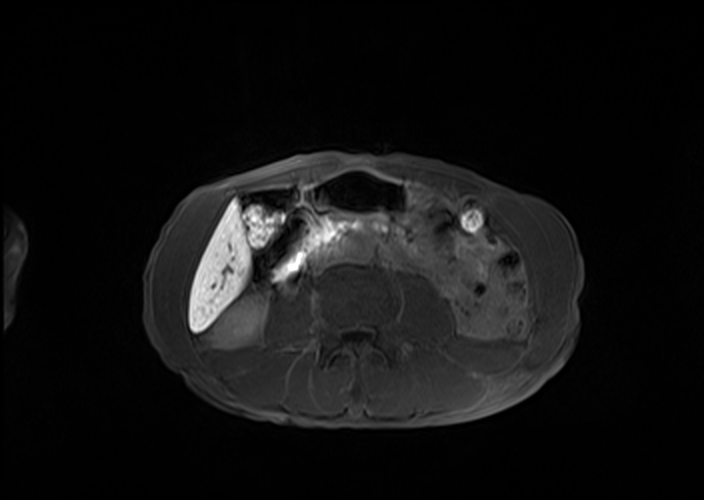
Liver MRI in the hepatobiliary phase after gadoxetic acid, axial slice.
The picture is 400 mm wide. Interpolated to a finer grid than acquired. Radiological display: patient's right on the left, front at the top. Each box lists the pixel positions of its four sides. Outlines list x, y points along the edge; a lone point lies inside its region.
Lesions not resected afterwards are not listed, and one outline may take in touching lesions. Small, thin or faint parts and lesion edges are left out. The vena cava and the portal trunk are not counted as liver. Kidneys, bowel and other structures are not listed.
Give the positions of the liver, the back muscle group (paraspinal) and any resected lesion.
The liver occupies outline (232, 200) (239, 210) (249, 252) (245, 281) (237, 295) (205, 329) (192, 331) (188, 308) (194, 274). Right back muscle group (paraspinal): (294, 382). The left back muscle group (paraspinal) occupies outline (414, 346) (429, 348) (468, 376) (475, 376) (479, 380) (477, 393) (461, 407) (428, 411) (430, 406) (426, 405) (407, 415) (370, 415) (366, 411) (372, 401) (370, 366) (375, 364) (388, 372) (399, 372).
No lesion that was later resected is cut by this slice.